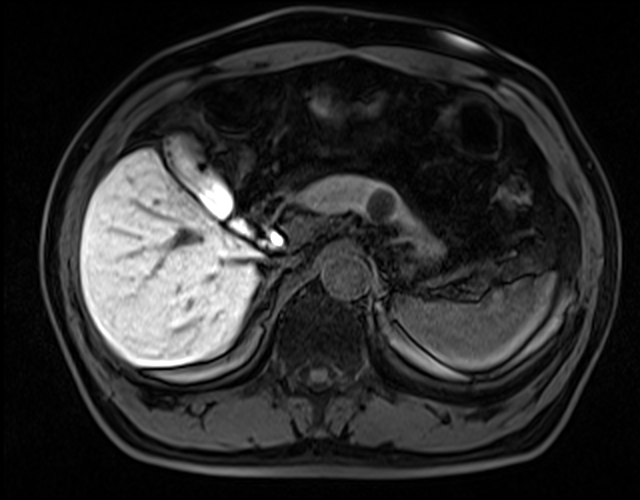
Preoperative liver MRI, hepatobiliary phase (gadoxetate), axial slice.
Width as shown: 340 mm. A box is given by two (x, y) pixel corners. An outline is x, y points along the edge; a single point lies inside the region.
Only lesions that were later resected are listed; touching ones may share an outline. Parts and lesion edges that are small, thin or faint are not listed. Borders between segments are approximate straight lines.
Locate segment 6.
(80, 260)-(263, 369).
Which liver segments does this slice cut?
Segments 5 and 6.
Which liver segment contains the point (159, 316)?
Segment 6.